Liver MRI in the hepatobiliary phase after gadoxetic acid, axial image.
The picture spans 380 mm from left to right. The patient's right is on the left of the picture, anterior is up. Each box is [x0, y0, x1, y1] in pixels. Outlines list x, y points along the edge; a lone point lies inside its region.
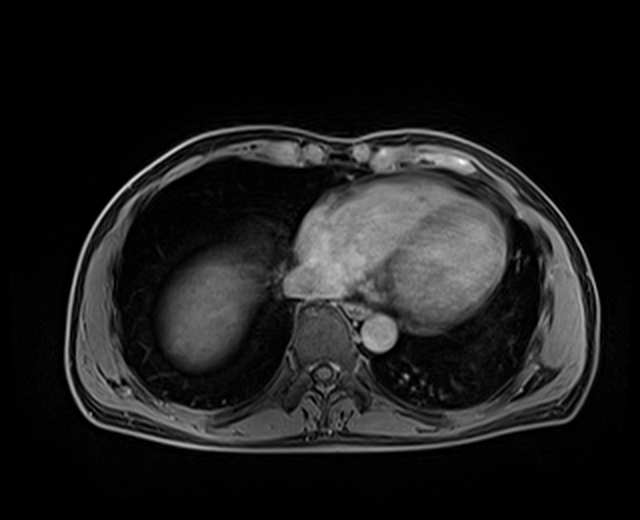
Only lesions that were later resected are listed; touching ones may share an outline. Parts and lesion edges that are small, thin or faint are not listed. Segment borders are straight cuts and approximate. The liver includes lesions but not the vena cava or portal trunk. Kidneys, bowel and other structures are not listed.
{"liver": "outline 218,266 229,270 239,284 233,325 209,353 182,353 172,341 170,328 186,288 198,274"}
No resected lesion lies on this slice.